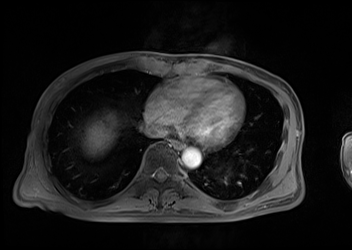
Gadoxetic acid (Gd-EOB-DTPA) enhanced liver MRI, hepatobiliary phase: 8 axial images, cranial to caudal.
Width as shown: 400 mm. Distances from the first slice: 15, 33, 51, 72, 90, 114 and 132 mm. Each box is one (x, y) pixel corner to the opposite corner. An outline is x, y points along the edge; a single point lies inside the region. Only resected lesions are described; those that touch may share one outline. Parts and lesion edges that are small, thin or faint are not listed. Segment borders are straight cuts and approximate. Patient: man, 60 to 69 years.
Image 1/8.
Cuts segment VIII.
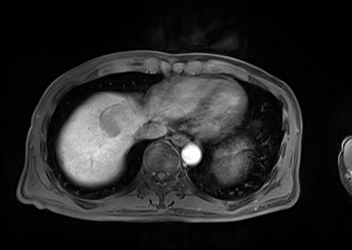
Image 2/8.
Cuts segments IV, VII and VIII. Hepatic lesion at (99, 104) to (130, 137), located in segment VIII with extension into segment IV, 40 mm across on this slice.
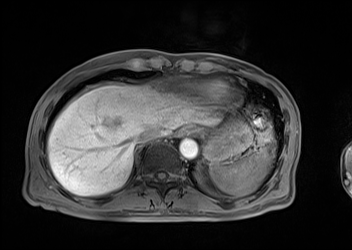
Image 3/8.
Cuts segments II, IV, VII and VIII. Hepatic lesion at (102, 115) to (122, 129), located in segment VIII, partly also segment IV, 24 mm across on this slice, darker than the surrounding parenchyma.
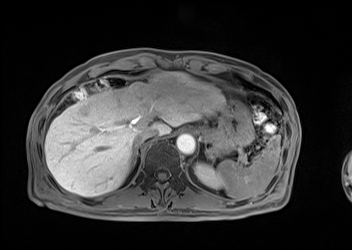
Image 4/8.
Cuts segments I, II, IV, VII and VIII.
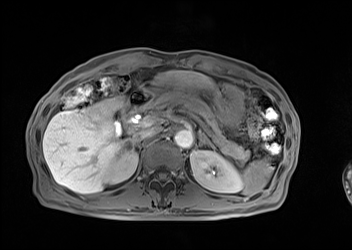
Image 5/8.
Cuts segments III, IV, V and VI.
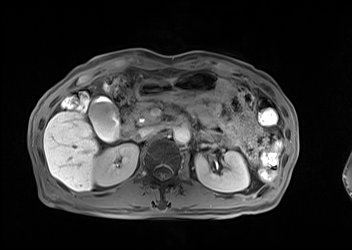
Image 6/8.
Cuts segments V and VI.
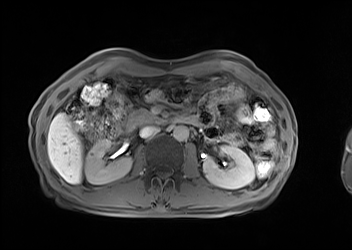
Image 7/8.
Cuts the liver.
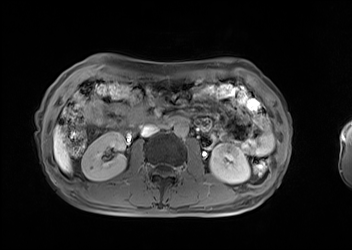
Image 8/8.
Cuts the liver.
Overall: hepatic lesion in segment VIII, partly also segment IV, up to 40 mm across; later resected. Pathology after resection: hepatocellular carcinoma. Non-tumoral liver on pathology: fibrosis or cirrhosis.